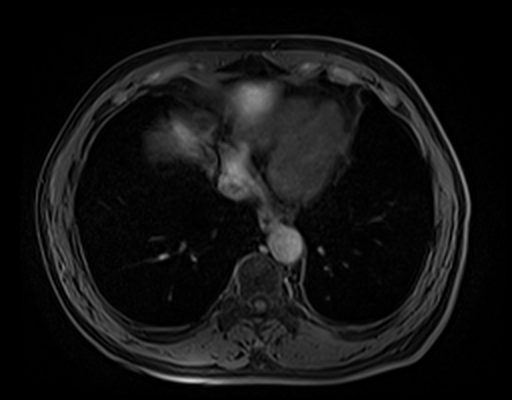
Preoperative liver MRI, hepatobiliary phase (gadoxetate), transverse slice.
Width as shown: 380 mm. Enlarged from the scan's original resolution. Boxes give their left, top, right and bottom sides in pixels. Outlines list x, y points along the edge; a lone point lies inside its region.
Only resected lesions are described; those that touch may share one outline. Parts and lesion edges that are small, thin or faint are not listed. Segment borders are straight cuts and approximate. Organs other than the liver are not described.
Segment 2 lies at (253, 99). Segment 4 lies at (179, 137).
No resected lesion lies on this slice.